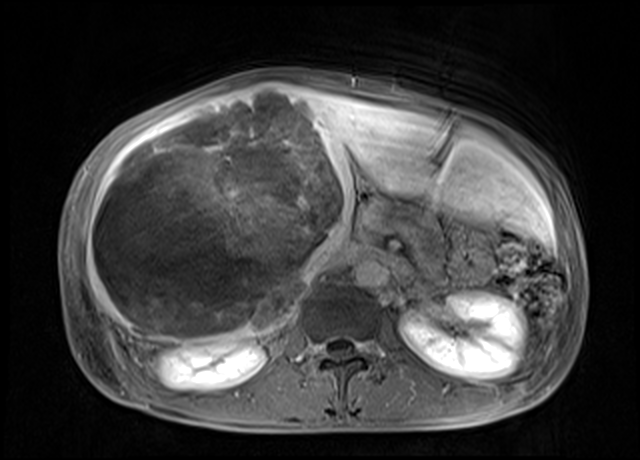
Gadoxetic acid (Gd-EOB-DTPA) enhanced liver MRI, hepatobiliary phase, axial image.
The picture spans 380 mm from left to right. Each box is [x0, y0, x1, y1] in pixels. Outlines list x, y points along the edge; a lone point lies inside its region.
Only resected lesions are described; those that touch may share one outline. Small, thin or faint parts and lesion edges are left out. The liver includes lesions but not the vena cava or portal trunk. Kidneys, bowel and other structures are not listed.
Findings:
- Liver: outline 262,84 303,84 441,118 443,131 429,152 434,166 460,126 485,130 539,182 559,226 559,253 517,225 450,217 419,193 390,193 352,159 355,207 347,241 271,331 253,339 176,341 124,329 88,281 92,212 106,168 156,120
- Right paraspinal muscle group (erector spinae): (282, 398)
- Left paraspinal muscle group (erector spinae): (400, 397)
- Lesion: outline 264,88 309,102 343,186 341,219 305,264 307,287 259,333 244,325 182,339 132,329 92,253 92,224 116,166 204,106 251,108; longest diameter 171 mm here; hypointense to the surrounding liver